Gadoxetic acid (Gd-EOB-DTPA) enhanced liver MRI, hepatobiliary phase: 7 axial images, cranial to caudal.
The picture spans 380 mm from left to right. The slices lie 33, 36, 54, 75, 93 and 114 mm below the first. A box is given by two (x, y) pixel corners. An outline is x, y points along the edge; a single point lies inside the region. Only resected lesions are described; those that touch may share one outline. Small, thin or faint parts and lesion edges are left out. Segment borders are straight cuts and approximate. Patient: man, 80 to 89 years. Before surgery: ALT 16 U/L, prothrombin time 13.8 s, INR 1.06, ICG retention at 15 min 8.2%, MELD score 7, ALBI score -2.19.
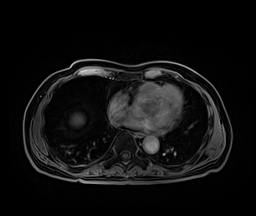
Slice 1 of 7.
Cuts segment VIII.
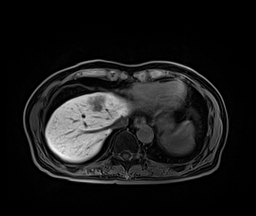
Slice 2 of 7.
Cuts segments II, IV, VII and VIII. Hepatic lesion at (86, 95)-(105, 111), lying in segment IV, 31 mm across on this slice, darker than the surrounding parenchyma.
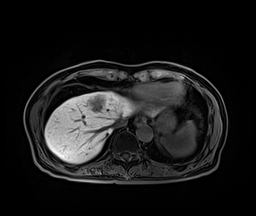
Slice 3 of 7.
Cuts segments II, IV, VII and VIII. Hepatic lesion at (86, 94)-(105, 112), located in segment IV, partly also segment VIII, longest diameter 33 mm here, hypointense to the surrounding liver.
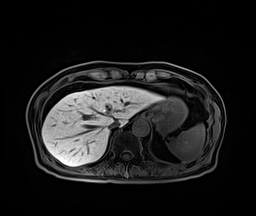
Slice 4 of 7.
Cuts segments I, II, IV, VII and VIII.
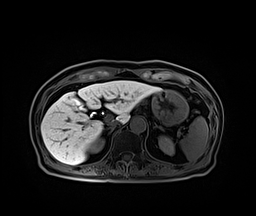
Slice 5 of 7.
Cuts segments I, III, IV, V and VI.
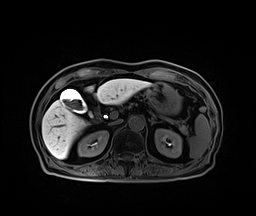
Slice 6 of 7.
Cuts segments III, V and VI.
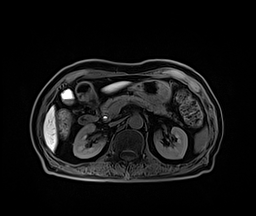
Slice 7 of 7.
Cuts the liver.
Summary: hepatic lesion in segment IV, up to 33 mm across; later resected. Pathology after resection: hepatocellular carcinoma.
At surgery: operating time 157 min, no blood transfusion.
Outcome: no grade B/C post-hepatectomy liver failure.